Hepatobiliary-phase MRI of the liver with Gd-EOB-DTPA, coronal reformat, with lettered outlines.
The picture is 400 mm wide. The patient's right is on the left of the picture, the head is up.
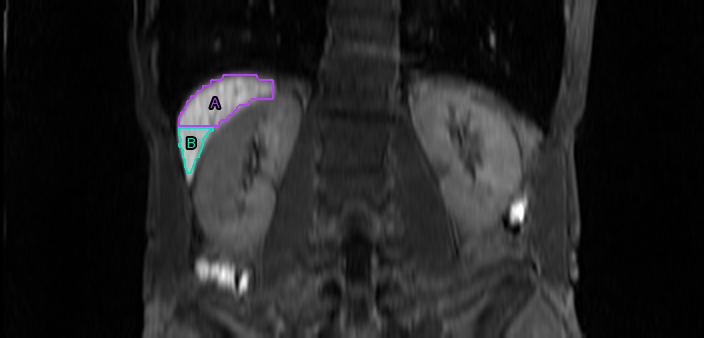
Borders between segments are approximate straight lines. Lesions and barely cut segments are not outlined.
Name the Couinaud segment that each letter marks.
A: segment VII
B: segment VI